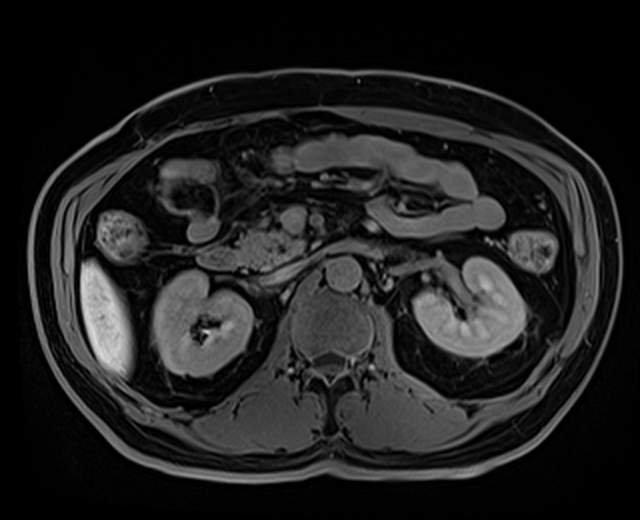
Hepatobiliary-phase MRI of the liver with Gd-EOB-DTPA, axial image.
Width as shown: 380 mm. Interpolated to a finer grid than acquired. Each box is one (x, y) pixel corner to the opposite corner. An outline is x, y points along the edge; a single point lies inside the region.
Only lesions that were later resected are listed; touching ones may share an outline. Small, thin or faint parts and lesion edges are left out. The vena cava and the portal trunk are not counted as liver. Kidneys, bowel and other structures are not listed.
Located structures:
- Liver: outline 92,262 113,286 127,318 129,365 125,371 110,369 102,363 90,341 82,307 80,278 82,268
- Right paraspinal musculature: outline 278,380 289,380 300,392 317,394 321,402 321,427 309,430 313,438 309,443 293,449 284,449 280,445 275,451 244,453 214,445 194,429 196,420 241,402
- Left paraspinal musculature: outline 372,382 383,382 396,392 424,404 461,410 469,425 459,435 425,449 362,447 340,423 336,408 340,398 350,392 357,392 367,400 370,397 368,384